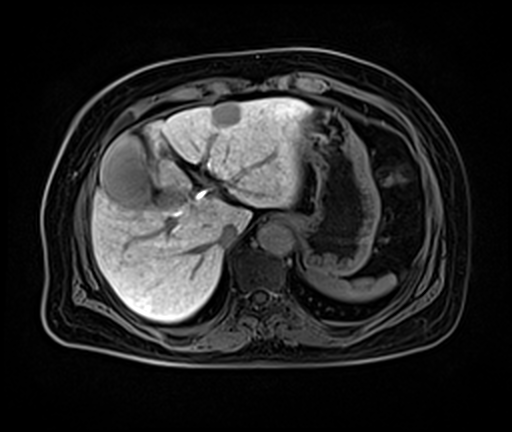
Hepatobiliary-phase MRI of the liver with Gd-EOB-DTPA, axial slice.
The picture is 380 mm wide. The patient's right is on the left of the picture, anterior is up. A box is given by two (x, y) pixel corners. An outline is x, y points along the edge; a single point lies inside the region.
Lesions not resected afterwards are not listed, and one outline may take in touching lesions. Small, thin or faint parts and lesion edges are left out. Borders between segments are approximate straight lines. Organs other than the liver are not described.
Couinaud segment I occupies outline (220, 202) (243, 206) (251, 212) (251, 219) (241, 231) (238, 231) (233, 225) (224, 225) (218, 219) (216, 208). Couinaud segment III is seen at outline (264, 98) (291, 98) (309, 106) (299, 120) (295, 144) (297, 187) (293, 199) (279, 207) (254, 207) (240, 201) (205, 163) (182, 157) (164, 131) (168, 118) (186, 110). Couinaud segment IV lies at outline (156, 122) (163, 122) (163, 131) (169, 140) (168, 141) (165, 137) (163, 138) (163, 145) (159, 148) (157, 153) (154, 151) (154, 142) (148, 133) (148, 128) and outline (158, 158) (169, 158) (172, 162) (175, 162) (175, 165) (189, 180) (189, 187) (187, 189) (168, 189) (156, 185) (154, 170) and outline (202, 198) (205, 198) (206, 200) (219, 200) (219, 203) (215, 208) (217, 215) (212, 215) (211, 213) (206, 213) (205, 211) (200, 211) (199, 209) (190, 207) (192, 202) (201, 200). Couinaud segment VII is seen at outline (214, 244) (223, 250) (221, 269) (215, 287) (195, 311) (175, 321) (152, 319) (134, 311) (122, 301) (104, 275) (104, 272) (116, 268). Couinaud segment VIII occupies outline (98, 190) (103, 190) (114, 204) (128, 210) (193, 208) (217, 216) (223, 224) (223, 229) (213, 245) (102, 271) (92, 243) (92, 210) (94, 196). The focal liver lesion is seen at outline (220, 102) (233, 102) (241, 108) (239, 123) (229, 127) (216, 127) (210, 121) (210, 110), located in Couinaud segment III, longest diameter 25 mm here, hypointense to the surrounding liver.